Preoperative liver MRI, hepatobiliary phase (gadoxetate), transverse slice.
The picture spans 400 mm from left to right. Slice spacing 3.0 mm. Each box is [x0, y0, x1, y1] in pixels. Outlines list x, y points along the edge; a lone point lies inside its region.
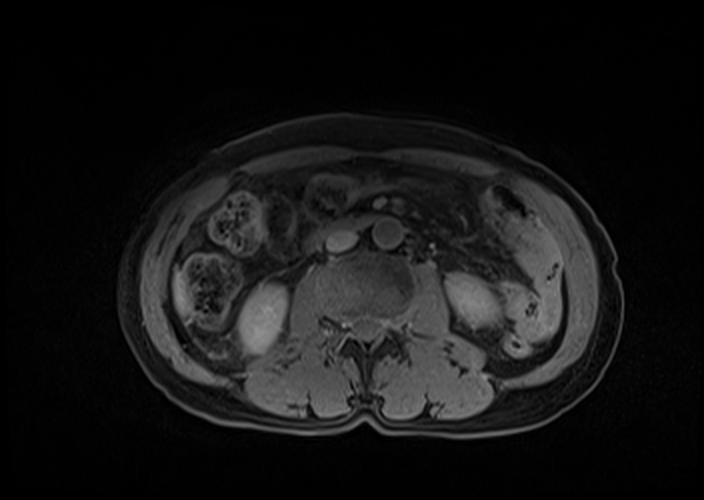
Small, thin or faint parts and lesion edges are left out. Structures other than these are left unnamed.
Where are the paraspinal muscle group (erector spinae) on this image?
Right paraspinal muscle group (erector spinae): [246, 352, 355, 417]. The left paraspinal muscle group (erector spinae) is seen at [374, 342, 489, 417].